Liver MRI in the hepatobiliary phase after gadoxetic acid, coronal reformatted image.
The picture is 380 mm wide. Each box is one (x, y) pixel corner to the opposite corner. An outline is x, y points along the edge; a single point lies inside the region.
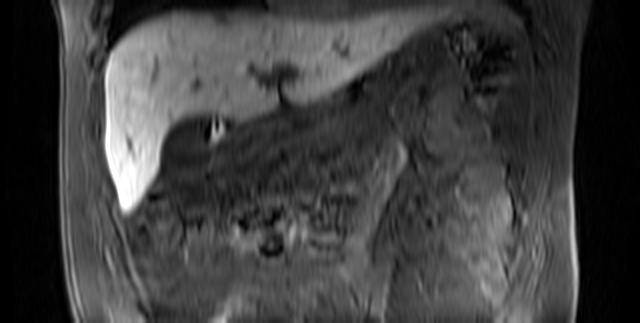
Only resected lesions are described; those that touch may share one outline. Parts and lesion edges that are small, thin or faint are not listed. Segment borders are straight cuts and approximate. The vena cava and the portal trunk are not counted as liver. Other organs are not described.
Liver: outline 405,5 456,5 457,14 409,35 318,102 291,102 286,88 302,75 300,68 273,66 257,78 277,93 268,112 177,117 161,139 157,172 137,203 122,208 106,152 106,68 110,52 140,21 165,10 213,21 225,15 352,21.